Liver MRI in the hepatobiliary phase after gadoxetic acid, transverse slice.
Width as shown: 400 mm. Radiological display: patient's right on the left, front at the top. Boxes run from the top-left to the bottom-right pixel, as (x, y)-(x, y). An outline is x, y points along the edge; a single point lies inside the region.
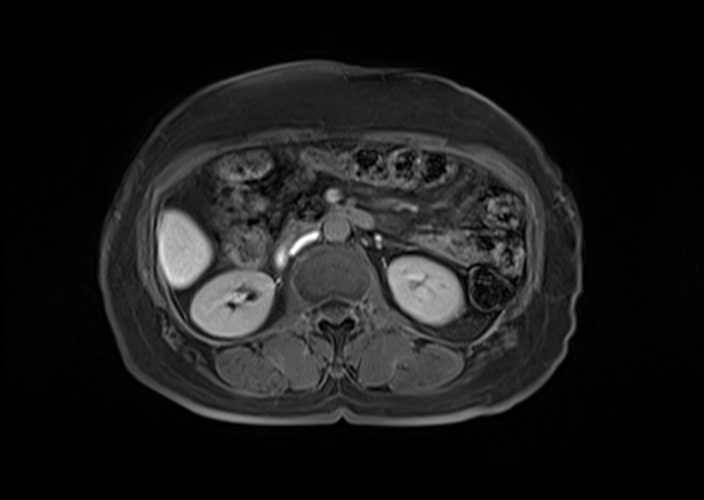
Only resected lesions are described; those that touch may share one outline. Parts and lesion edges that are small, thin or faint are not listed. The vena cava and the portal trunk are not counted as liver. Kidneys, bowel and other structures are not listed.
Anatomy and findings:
- Liver: outline (170, 208) (187, 214) (209, 236) (215, 252) (201, 275) (185, 287) (170, 287) (158, 269) (158, 214)
- Right paraspinal muscle group (erector spinae): outline (280, 334) (299, 334) (306, 340) (323, 338) (331, 344) (331, 357) (321, 368) (315, 389) (302, 391) (292, 385) (279, 393) (250, 391) (230, 383) (220, 373) (218, 360) (226, 350) (247, 348) (263, 358) (266, 344)
- Left paraspinal muscle group (erector spinae): outline (376, 332) (407, 338) (413, 344) (414, 354) (426, 344) (449, 346) (461, 354) (463, 369) (457, 377) (427, 389) (396, 389) (389, 383) (364, 385) (360, 381) (360, 370) (346, 355) (346, 346) (360, 336)
This slice passes through no resected lesion.